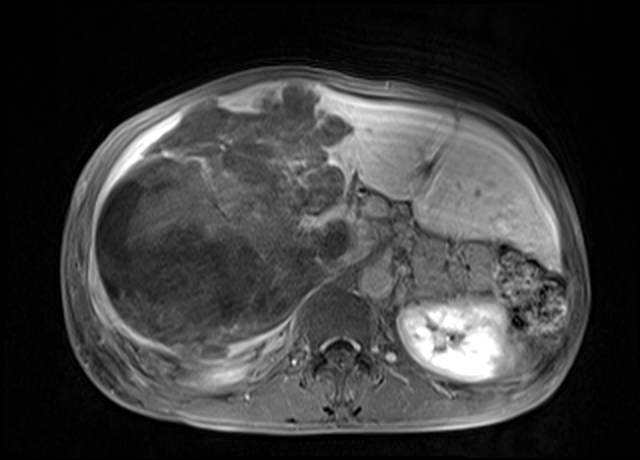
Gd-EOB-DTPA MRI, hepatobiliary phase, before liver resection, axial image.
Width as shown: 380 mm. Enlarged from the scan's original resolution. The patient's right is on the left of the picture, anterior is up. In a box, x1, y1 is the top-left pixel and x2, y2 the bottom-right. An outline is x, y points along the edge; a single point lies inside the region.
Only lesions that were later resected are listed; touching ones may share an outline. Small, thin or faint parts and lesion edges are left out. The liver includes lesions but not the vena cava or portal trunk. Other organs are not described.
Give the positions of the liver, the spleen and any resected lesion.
The liver lies at x1=88 y1=82 x2=561 y2=361. The spleen is seen at outline 558,332 565,334 565,339 561,342 561,345 551,355 548,355 531,373 518,375 516,373 516,366 520,361 520,356 524,353 528,338 530,336 543,336 544,334 557,334. The lesion lies at x1=94 y1=82 x2=409 y2=361, measuring 190 mm on this slice, darker than the surrounding parenchyma.